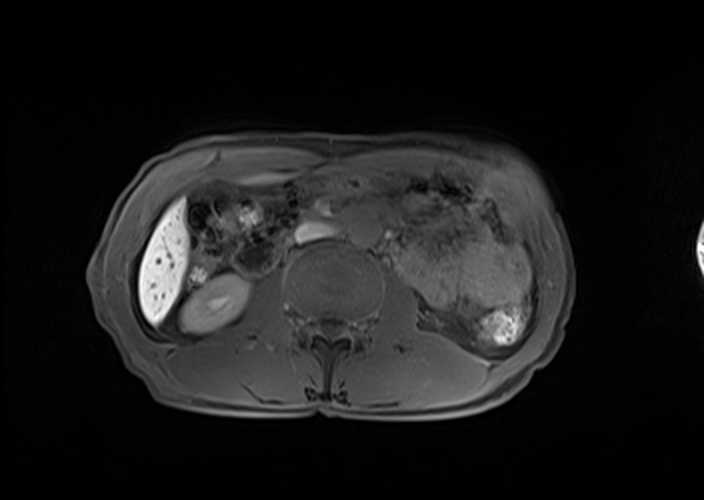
Preoperative liver MRI, hepatobiliary phase (gadoxetate), axial slice.
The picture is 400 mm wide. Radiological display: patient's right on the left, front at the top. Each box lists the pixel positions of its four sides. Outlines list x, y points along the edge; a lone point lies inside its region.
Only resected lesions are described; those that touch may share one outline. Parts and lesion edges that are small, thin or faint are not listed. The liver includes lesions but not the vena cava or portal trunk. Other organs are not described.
{"liver": "outline (184, 194) (185, 227) (189, 232) (187, 265) (175, 303) (159, 325) (152, 325) (146, 319) (138, 297) (140, 264) (156, 224)", "right paraspinal musculature": "outline (258, 346) (281, 346) (290, 352) (311, 354) (319, 364) (319, 385) (304, 389) (297, 405) (275, 399) (260, 401) (259, 397) (238, 401) (196, 389) (178, 371) (178, 358) (184, 354) (245, 352)", "left paraspinal musculature": "outline (374, 350) (389, 350) (400, 356) (424, 360) (457, 360) (477, 368) (477, 381) (471, 389) (443, 401) (352, 403) (340, 387) (338, 372) (342, 371) (342, 362) (350, 356) (365, 360)"}
This slice passes through no resected lesion.